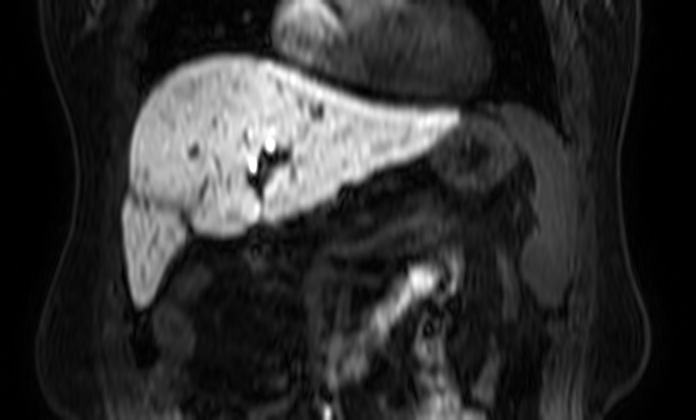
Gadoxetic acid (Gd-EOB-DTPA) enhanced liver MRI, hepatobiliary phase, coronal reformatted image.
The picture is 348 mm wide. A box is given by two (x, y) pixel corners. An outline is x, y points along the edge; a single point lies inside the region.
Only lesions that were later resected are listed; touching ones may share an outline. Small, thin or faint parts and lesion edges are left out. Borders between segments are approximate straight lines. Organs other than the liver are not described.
Segment II lies at (290, 84)-(457, 159). Segment III is seen at outline (291, 160) (391, 162) (375, 167) (360, 179) (341, 183) (331, 195) (325, 195) (312, 207) (303, 207) (280, 223) (261, 223) (260, 220) (264, 218) (260, 215) (264, 202) (264, 181) (270, 178) (275, 168). Segment IV lies at outline (225, 52) (315, 86) (303, 134) (247, 165) (257, 169) (245, 177) (261, 201) (257, 222) (206, 235) (212, 169) (160, 138) (196, 136) (180, 126) (196, 117) (162, 101) (184, 90) (185, 64). Segment V lies at (120, 160)-(211, 307). Segment VIII: outline (179, 68) (185, 69) (181, 73) (183, 90) (169, 91) (161, 102) (170, 104) (171, 112) (194, 116) (179, 126) (192, 128) (197, 134) (159, 138) (168, 140) (175, 152) (205, 158) (130, 159) (144, 105) (154, 89).
This slice passes through no resected lesion.